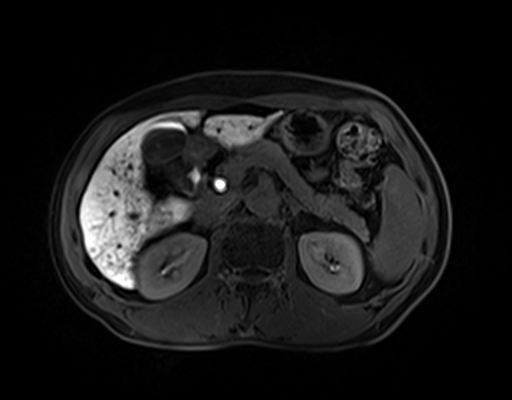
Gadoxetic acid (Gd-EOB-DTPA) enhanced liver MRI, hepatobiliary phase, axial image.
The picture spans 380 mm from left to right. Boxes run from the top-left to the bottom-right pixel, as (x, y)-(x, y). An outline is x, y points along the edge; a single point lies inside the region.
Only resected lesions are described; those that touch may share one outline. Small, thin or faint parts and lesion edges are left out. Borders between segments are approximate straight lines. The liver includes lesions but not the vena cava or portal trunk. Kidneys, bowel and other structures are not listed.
Findings:
- Liver: outline (140, 124) (149, 126) (139, 144) (139, 183) (149, 198) (149, 207) (159, 210) (164, 202) (175, 198) (185, 204) (185, 217) (148, 235) (137, 246) (129, 258) (129, 273) (133, 285) (124, 287) (106, 277) (90, 257) (84, 243) (80, 208) (88, 184) (104, 154) (116, 140) and box (204, 114)-(277, 145)
- Spleen: (374, 166)-(419, 279)
- Right paraspinal muscle group: (132, 292)-(245, 339)
- Left paraspinal muscle group: (252, 292)-(369, 341)